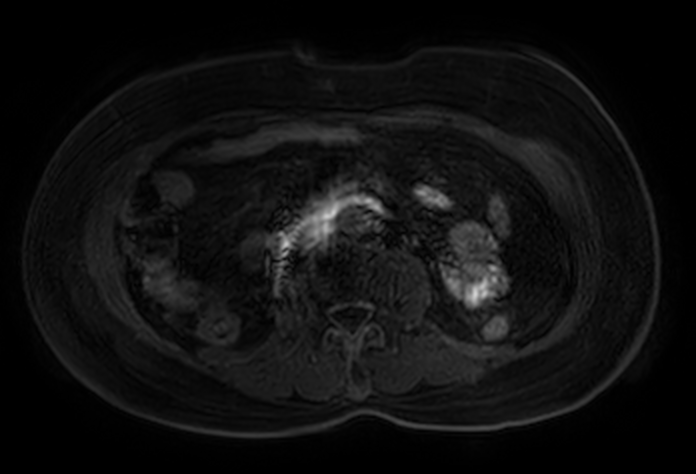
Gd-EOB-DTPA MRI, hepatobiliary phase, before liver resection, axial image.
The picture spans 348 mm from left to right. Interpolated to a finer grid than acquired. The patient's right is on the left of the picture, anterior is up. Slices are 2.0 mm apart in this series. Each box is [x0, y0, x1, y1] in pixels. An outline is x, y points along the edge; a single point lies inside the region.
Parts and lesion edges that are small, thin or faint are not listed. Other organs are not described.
The right paraspinal muscle group (erector spinae) is seen at outline 306,332 316,340 327,340 341,358 343,385 329,399 310,399 300,395 297,387 291,388 289,397 274,397 234,381 232,366 251,360 286,336. The left paraspinal muscle group (erector spinae) is seen at outline 410,334 433,336 445,342 456,354 467,358 469,369 457,381 416,381 403,393 386,391 376,381 370,354 383,352 396,338.